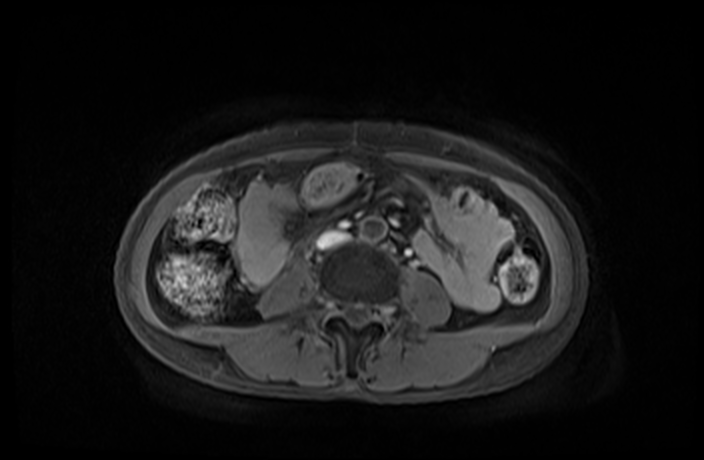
Preoperative liver MRI, hepatobiliary phase (gadoxetate), axial image.
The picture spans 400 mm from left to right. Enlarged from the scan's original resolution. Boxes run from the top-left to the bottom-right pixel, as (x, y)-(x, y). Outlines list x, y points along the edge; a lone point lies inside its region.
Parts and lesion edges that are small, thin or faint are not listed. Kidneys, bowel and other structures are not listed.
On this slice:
- Right paraspinal muscle group (erector spinae): outline (276, 326) (285, 326) (290, 334) (297, 334) (300, 344) (306, 338) (329, 342) (333, 348) (333, 363) (327, 370) (327, 383) (300, 383) (279, 377) (260, 379) (244, 371) (232, 359) (228, 348) (240, 338)
- Left paraspinal muscle group (erector spinae): outline (426, 338) (465, 342) (483, 348) (485, 357) (471, 375) (455, 383) (401, 387) (376, 387) (370, 383) (372, 378) (366, 375) (366, 362) (376, 342) (383, 340) (390, 346) (399, 344) (405, 348) (410, 342)